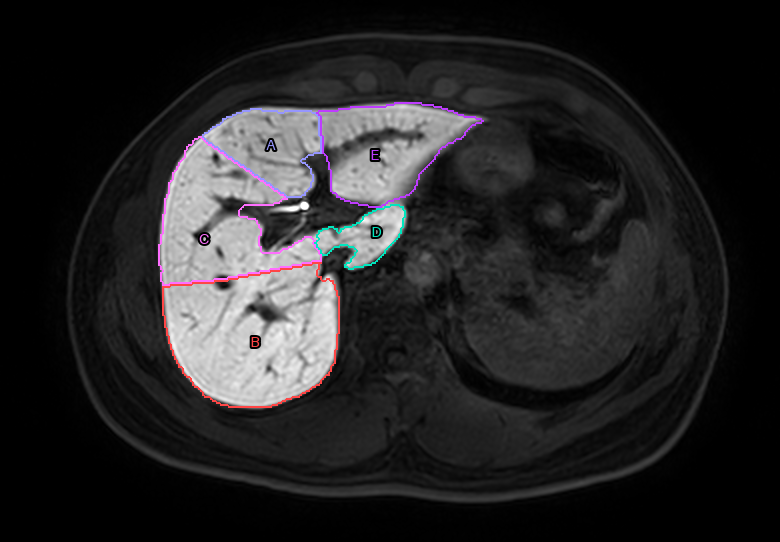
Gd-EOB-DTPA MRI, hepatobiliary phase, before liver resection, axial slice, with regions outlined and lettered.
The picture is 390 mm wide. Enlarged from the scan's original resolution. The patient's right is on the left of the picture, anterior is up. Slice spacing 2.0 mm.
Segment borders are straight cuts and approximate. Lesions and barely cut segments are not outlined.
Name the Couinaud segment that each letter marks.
A: segment IV
B: segment VII
C: segment VIII
D: segment I
E: segment III